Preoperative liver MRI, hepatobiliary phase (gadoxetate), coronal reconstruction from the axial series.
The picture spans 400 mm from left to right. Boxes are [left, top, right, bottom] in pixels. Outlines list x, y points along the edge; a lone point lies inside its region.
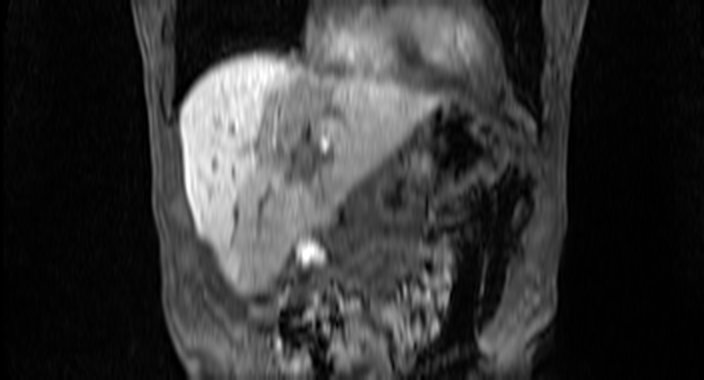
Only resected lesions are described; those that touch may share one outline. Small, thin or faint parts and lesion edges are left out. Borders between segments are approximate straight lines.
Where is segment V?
Outline 184,148 243,148 229,170 231,188 235,191 235,225 229,246 235,257 247,265 249,275 238,284 229,284 222,278 226,270 220,267 216,249 203,242 194,230 186,199.
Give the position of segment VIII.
Outline 225,58 256,58 259,63 270,63 267,72 281,75 279,93 265,106 265,114 255,122 251,141 244,147 183,147 180,112 186,96 197,79.
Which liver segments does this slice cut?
Segments II, III, IV, V and VIII.
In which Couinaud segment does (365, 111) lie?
Segment II.